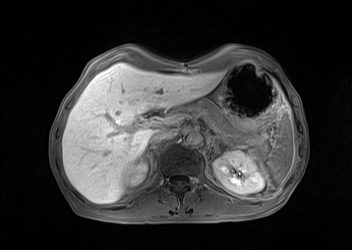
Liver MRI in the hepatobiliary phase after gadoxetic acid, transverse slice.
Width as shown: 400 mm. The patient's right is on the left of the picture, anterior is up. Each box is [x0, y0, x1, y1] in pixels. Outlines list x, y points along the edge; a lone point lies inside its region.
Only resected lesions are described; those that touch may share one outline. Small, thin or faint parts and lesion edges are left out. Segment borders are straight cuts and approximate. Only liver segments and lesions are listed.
Segment III lies at (171, 90). Segment IV: (138, 87). Segment V is seen at (100, 122). Segment VI: (98, 177).
No resected lesion lies on this slice.